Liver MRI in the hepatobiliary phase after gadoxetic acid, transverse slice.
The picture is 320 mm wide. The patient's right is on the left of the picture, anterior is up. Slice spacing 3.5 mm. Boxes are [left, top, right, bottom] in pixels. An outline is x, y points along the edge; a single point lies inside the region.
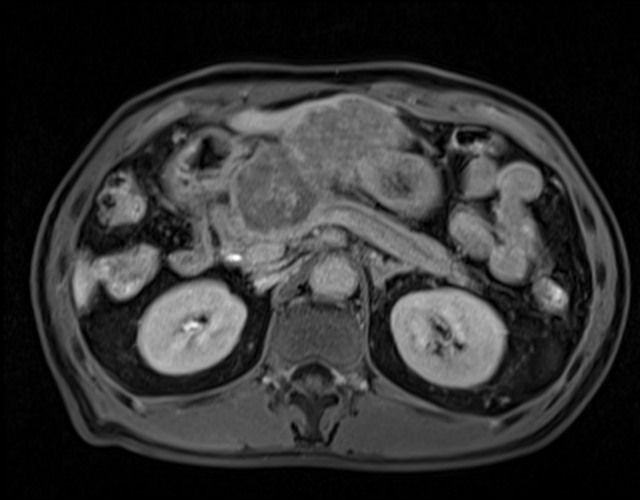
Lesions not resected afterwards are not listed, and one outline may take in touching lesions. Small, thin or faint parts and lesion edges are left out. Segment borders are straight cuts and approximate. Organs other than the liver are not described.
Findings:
- Segment III: [228, 94, 409, 237]
- Segment V: (84, 283)
- Liver lesion: outline 356,94 401,122 407,132 405,145 370,151 332,171 309,221 277,233 252,233 242,227 236,217 234,180 248,158 262,146 285,150 284,130 304,110; lying in segment III; 96 mm across on this slice; darker than the surrounding parenchyma